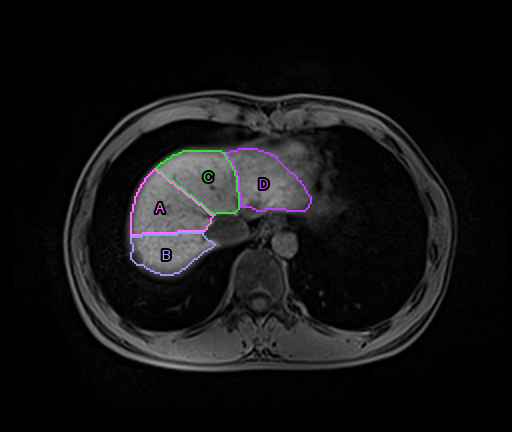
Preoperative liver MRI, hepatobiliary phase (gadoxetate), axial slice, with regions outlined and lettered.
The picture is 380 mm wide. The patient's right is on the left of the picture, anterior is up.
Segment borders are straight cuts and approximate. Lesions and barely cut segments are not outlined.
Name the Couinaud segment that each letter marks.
A: segment 8
B: segment 7
C: segment 4
D: segment 2